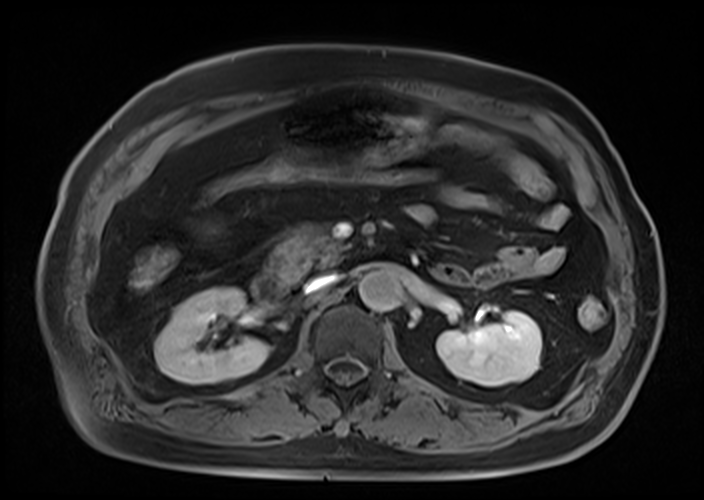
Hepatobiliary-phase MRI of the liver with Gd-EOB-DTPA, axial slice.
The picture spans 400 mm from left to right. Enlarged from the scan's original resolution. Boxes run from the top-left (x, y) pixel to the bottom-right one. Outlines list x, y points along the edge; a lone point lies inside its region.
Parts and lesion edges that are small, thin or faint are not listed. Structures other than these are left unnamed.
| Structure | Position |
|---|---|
| right back muscle group (paraspinal) | (164, 394) to (337, 441) |
| left back muscle group (paraspinal) | (350, 396) to (513, 449) |